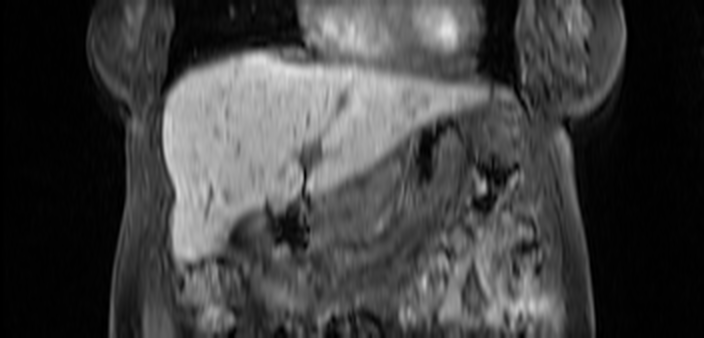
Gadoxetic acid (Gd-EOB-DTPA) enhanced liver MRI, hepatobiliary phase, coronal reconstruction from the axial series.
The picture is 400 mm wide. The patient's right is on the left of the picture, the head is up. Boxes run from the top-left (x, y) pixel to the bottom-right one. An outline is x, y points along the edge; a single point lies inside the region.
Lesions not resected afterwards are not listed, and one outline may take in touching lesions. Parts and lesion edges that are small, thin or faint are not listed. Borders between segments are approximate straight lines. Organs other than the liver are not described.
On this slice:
- Segment II: outline 324,69 386,69 389,74 404,74 407,79 470,79 473,85 483,85 485,93 466,110 451,110 445,120 437,120 434,126 421,126 408,136 399,136 394,147 317,147
- Segment III: outline 318,148 389,148 389,151 360,173 340,179 334,189 307,189 306,180 312,167 310,159 320,157
- Segment IV: outline 256,48 277,48 289,54 291,63 323,69 319,141 299,143 295,157 303,178 294,200 282,205 255,200 235,216 238,133 250,93 244,53
- Segment V: outline 166,164 237,164 237,199 235,205 225,207 233,215 225,236 211,252 191,252 188,258 176,257 176,186
- Segment VIII: outline 239,53 243,53 247,64 249,93 237,133 237,163 166,163 162,128 168,96 191,69 206,69 209,63 216,63 219,58 236,58
- Hepatic lesion: outline 225,185 229,186 229,188 233,191 233,194 235,196 235,199 231,202 230,205 223,205 222,204 222,196 220,194 220,191 224,188; located in segment V; measuring 12 mm on this slice